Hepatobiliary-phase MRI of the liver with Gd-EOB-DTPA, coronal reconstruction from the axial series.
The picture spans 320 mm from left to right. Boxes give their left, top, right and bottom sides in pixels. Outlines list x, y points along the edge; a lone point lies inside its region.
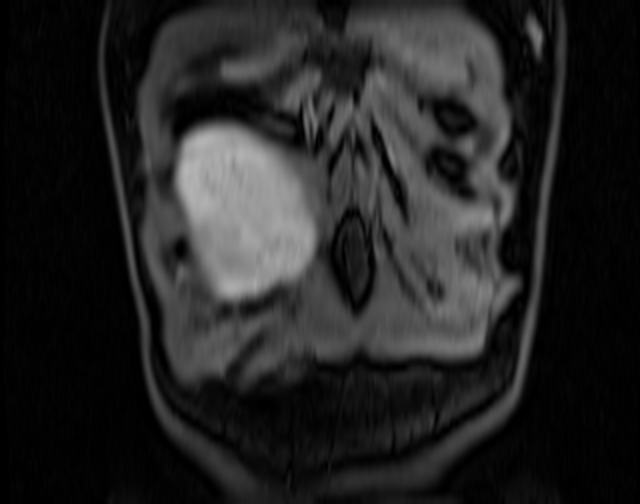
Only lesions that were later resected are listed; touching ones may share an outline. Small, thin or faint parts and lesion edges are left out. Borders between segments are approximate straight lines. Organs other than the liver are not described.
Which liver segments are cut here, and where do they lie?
Segment IV: outline (205, 126) (238, 126) (241, 133) (252, 133) (265, 147) (274, 147) (295, 176) (313, 232) (311, 257) (299, 267) (298, 279) (269, 279) (266, 286) (251, 286) (236, 300) (226, 299) (212, 232) (190, 215) (180, 187) (186, 141). Segment V lies at outline (195, 224) (204, 224) (205, 229) (211, 232) (215, 246) (215, 257) (221, 274) (221, 285) (218, 279) (208, 278) (208, 274) (214, 273) (216, 267) (214, 265) (204, 264) (204, 253) (202, 246) (198, 243) (194, 229).
This slice passes through no resected lesion.